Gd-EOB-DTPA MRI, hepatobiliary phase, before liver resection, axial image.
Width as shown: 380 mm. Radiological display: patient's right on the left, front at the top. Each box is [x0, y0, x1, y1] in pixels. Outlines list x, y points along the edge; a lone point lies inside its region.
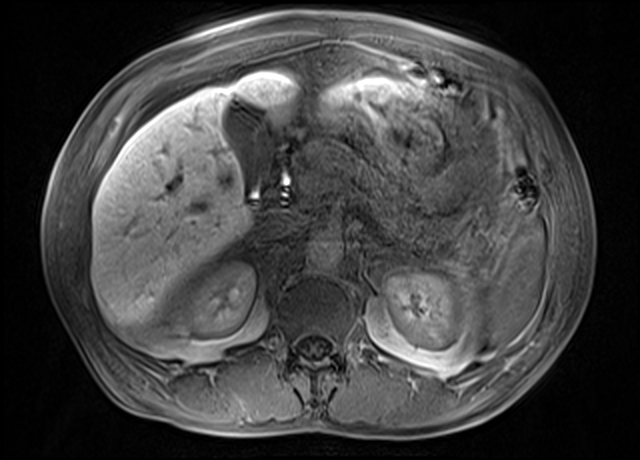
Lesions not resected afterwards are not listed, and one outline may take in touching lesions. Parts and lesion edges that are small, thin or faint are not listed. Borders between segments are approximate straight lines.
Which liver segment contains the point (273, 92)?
S4.
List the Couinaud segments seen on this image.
S3, S4, S5 and S6.
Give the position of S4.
Outline 260,72 269,72 270,74 283,76 293,84 293,93 289,101 281,109 270,111 246,99 243,95 230,91 230,88 235,86 242,78 252,74 259,74.
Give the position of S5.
Outline 206,88 217,88 225,94 221,135 245,188 237,211 106,175 120,150 140,128 166,108.
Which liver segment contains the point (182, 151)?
S5.